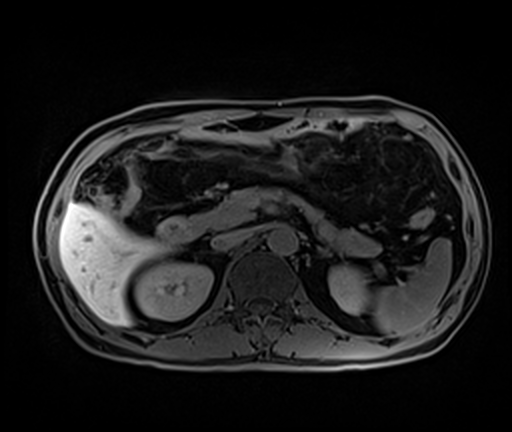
Gadoxetic acid (Gd-EOB-DTPA) enhanced liver MRI, hepatobiliary phase, axial image.
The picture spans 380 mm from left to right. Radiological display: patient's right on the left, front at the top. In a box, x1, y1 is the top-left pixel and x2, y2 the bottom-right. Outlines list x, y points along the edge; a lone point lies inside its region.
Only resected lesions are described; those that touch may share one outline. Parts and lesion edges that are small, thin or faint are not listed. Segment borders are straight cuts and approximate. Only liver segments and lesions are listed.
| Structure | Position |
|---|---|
| segment V (right anterior section, inferior) | (91, 244) |
| segment VI (right posterior section, inferior) | (104, 294) |